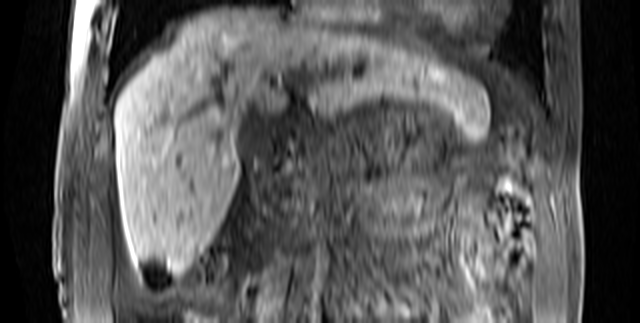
Preoperative liver MRI, hepatobiliary phase (gadoxetate), coronal reformatted image.
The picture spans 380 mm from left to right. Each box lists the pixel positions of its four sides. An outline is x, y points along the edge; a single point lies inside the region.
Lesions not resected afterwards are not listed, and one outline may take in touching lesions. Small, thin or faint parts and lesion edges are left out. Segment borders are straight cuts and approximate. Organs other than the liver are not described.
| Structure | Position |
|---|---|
| segment 2 | left=316, top=30, right=475, bottom=80 |
| segment 3 | outline (475, 80) (479, 82) (489, 112) (482, 135) (467, 135) (454, 112) (438, 100) (431, 100) (428, 95) (371, 95) (368, 100) (357, 100) (344, 110) (333, 110) (330, 115) (324, 110) (315, 110) (310, 104) (312, 92) (324, 81) |
| segment 4 | left=254, top=10, right=319, bottom=110 |
| segment 5 | left=114, top=106, right=243, bottom=292 |
| segment 8 | left=118, top=5, right=257, bottom=105 |
No lesion that was later resected is cut by this slice.